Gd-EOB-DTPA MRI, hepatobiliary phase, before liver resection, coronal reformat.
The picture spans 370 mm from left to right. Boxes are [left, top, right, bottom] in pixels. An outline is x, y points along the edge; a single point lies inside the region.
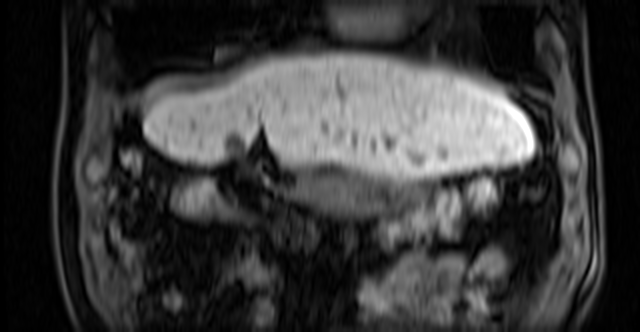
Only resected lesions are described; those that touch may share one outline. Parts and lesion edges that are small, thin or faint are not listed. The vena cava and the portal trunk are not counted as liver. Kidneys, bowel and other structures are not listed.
{"liver": "outline 333,52 372,52 410,67 442,67 490,88 523,115 533,136 531,154 512,165 473,165 423,175 420,181 391,181 388,175 362,175 348,165 285,165 262,123 244,155 208,165 175,160 146,133 152,110 169,93 218,88 267,57 330,57", "liver lesion": "outline 229,130 238,130 247,146 245,154 238,155 236,160 225,160 222,154 222,136; 19 mm across on this slice; darker than the surrounding parenchyma"}